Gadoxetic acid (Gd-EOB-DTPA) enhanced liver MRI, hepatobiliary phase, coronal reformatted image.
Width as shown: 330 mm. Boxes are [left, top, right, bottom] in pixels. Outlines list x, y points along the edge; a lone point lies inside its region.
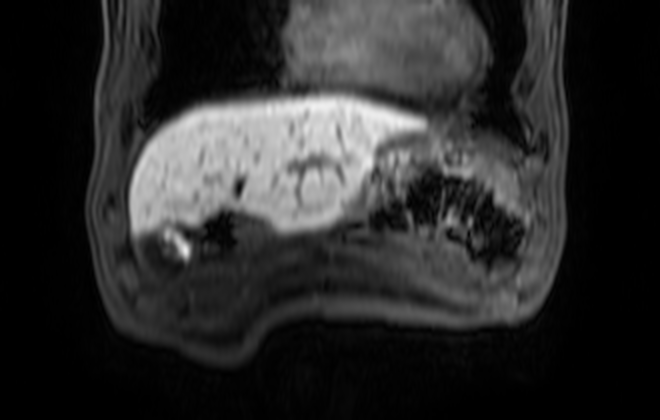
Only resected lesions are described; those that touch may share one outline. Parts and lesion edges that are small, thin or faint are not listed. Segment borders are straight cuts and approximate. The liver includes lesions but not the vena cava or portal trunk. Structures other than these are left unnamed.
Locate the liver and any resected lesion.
Liver: [130, 92, 425, 231].